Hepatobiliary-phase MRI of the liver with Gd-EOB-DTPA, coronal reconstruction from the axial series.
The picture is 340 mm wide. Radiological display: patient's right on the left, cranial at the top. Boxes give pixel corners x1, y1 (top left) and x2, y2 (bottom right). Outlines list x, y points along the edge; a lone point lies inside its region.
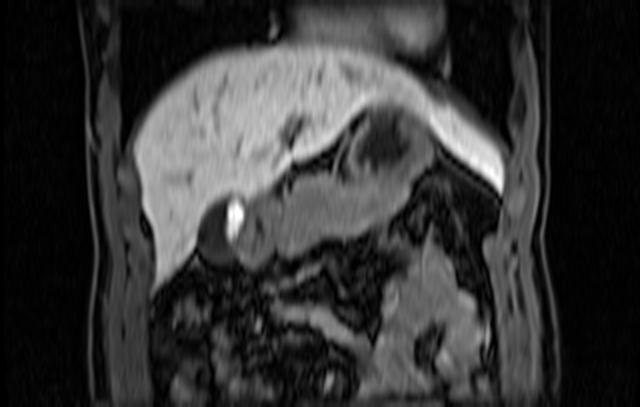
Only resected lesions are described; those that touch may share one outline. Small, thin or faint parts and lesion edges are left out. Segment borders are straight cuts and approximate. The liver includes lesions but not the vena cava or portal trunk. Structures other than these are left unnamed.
{"liver": "outline 269,45 358,45 385,57 493,148 501,190 453,152 422,112 361,106 320,152 291,157 266,191 256,197 229,191 211,202 191,252 159,282 136,156 144,120 174,80 204,57 266,51"}